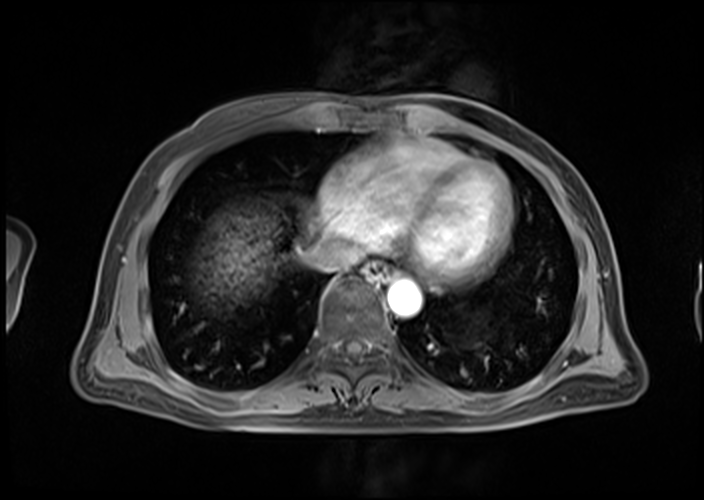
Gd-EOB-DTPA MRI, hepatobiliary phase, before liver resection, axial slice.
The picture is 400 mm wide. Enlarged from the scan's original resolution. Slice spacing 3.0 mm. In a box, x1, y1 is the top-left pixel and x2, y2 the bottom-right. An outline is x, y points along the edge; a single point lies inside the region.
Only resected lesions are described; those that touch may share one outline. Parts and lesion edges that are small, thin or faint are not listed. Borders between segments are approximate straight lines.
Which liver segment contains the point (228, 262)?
Couinaud segment VIII.
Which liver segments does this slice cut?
Couinaud segments IV and VIII.